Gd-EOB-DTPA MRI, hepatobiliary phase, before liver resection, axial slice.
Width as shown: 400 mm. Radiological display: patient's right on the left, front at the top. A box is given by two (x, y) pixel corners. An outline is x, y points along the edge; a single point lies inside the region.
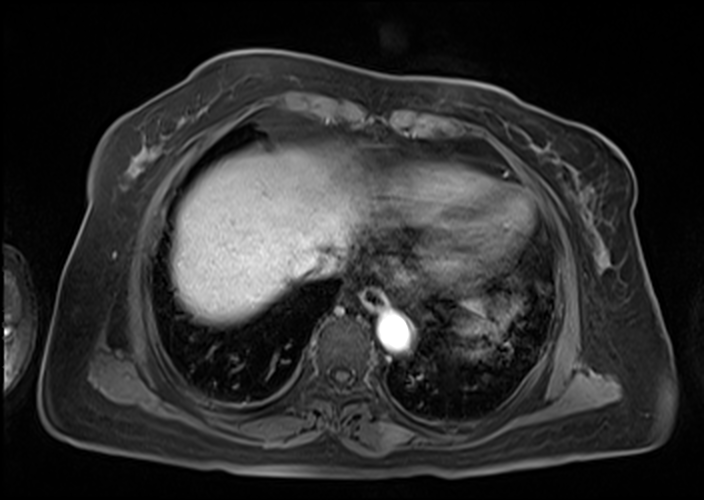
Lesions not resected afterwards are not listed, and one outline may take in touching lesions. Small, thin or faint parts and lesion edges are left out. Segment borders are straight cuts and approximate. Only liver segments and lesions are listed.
{"segment II (left lateral section, superior)": "outline (330, 160) (339, 162) (349, 170) (349, 173) (359, 186) (361, 203) (357, 211) (347, 220) (347, 225) (343, 228) (343, 231) (335, 239) (328, 241) (328, 226) (330, 225)", "segment IV (left medial section)": "outline (280, 146) (299, 146) (329, 158) (329, 225) (327, 241) (321, 245) (310, 241) (216, 167) (226, 158) (242, 152) (267, 152)", "segment VII (right posterior section, superior)": "outline (182, 288) (275, 289) (241, 313) (234, 313) (225, 317) (214, 317) (196, 311) (194, 306) (184, 297)", "segment VIII (right anterior section, superior)": "outline (214, 168) (219, 168) (313, 242) (317, 246) (317, 265) (299, 277) (286, 279) (279, 287) (180, 287) (176, 277) (180, 212) (192, 190)"}